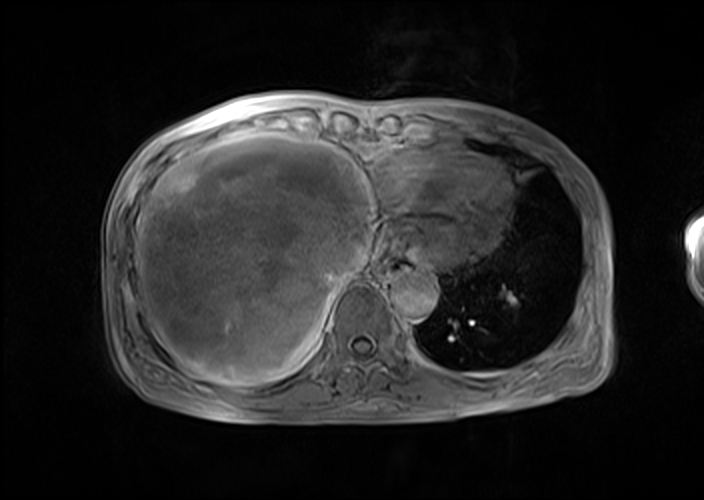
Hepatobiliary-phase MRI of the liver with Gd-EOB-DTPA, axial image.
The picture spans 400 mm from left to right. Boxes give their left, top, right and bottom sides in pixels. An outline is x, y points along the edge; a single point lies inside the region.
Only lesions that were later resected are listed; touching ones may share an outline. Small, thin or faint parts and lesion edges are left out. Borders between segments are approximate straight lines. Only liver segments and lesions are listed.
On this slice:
- Segment IV: outline (266, 132) (287, 132) (325, 140) (339, 146) (355, 160) (367, 176) (375, 198) (375, 229) (369, 249)
- Segment VII: outline (330, 288) (337, 288) (337, 291) (325, 312) (323, 325) (307, 351) (271, 379) (251, 383) (222, 383) (186, 367) (160, 335) (150, 313)
- Segment VIII: outline (246, 132) (265, 132) (269, 136) (363, 244) (365, 261) (341, 287) (148, 311) (138, 287) (136, 238) (142, 210) (156, 182) (174, 162) (208, 144)
- Focal liver lesion: outline (260, 132) (295, 136) (343, 152) (365, 180) (367, 233) (359, 259) (323, 304) (309, 337) (277, 365) (238, 377) (200, 363) (174, 345) (148, 295) (140, 234) (158, 180) (174, 164); in segment VIII with extension into segments VII and IV; longest diameter 146 mm here; hypointense relative to the liver